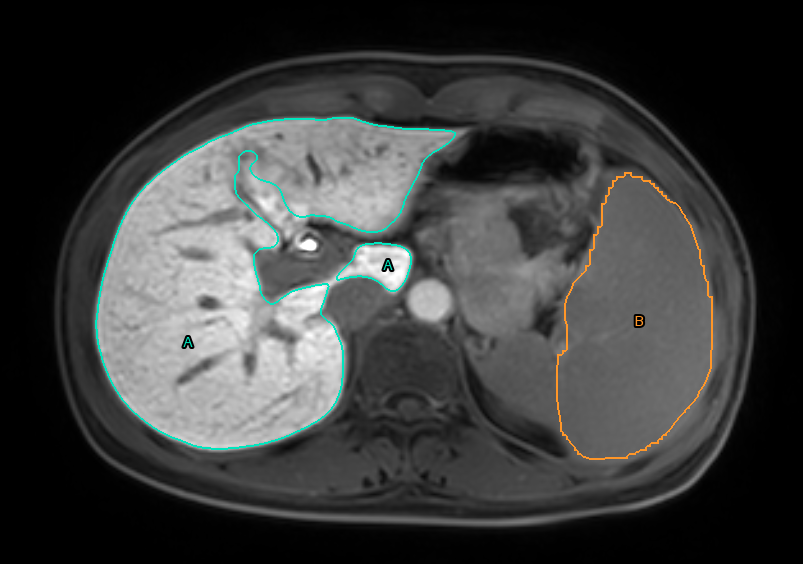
Preoperative liver MRI, hepatobiliary phase (gadoxetate), transverse slice, with lettered outlines.
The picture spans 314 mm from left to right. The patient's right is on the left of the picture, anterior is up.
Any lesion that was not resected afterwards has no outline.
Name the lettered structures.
A: liver
B: spleen